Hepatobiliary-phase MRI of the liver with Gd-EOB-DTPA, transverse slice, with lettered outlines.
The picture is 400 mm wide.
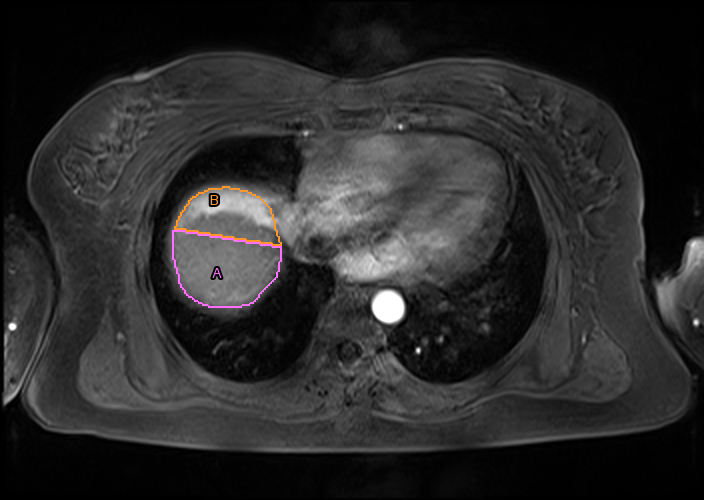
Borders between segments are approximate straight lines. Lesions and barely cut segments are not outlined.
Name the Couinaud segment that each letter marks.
A: segment VII
B: segment VIII